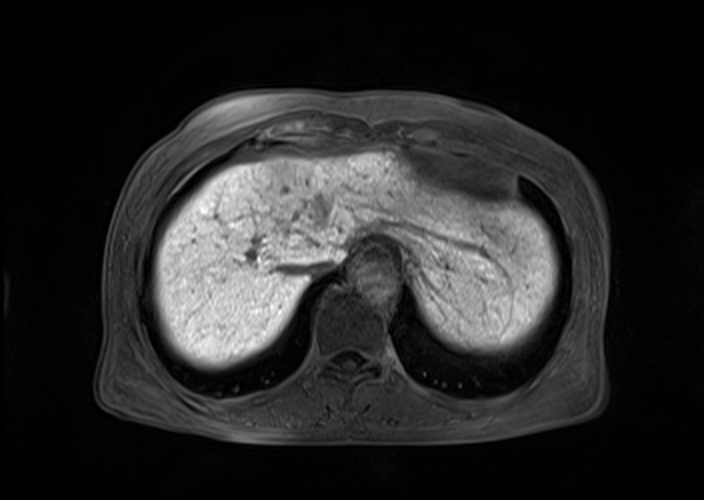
Liver MRI in the hepatobiliary phase after gadoxetic acid, axial slice.
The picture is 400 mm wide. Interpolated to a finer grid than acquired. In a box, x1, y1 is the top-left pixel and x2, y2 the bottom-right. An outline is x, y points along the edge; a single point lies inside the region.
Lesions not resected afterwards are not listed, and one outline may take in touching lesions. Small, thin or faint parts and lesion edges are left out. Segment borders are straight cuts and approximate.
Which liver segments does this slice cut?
Segments I, II, IV, VII and VIII.
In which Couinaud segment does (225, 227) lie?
Segment VIII.